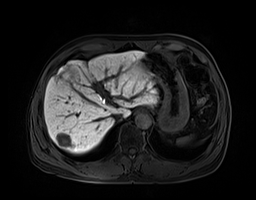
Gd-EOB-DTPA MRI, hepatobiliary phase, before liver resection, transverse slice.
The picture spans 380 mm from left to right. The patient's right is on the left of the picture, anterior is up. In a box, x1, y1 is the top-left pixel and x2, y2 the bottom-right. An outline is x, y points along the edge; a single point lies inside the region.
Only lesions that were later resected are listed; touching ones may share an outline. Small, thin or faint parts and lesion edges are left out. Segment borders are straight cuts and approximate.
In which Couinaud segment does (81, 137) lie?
S7.
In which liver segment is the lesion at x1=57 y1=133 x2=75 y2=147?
S7.
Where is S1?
x1=111 y1=107 x2=130 y2=117.
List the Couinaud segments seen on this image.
S1, S3, S4, S7 and S8.
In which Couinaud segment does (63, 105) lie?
S8.
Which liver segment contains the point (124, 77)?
S3.